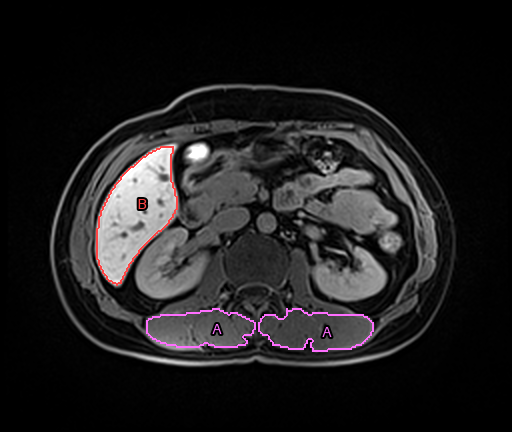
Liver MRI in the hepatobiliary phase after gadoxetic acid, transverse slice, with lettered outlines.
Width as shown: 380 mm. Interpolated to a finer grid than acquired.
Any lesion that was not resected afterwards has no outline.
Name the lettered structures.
A: paraspinal musculature
B: liver